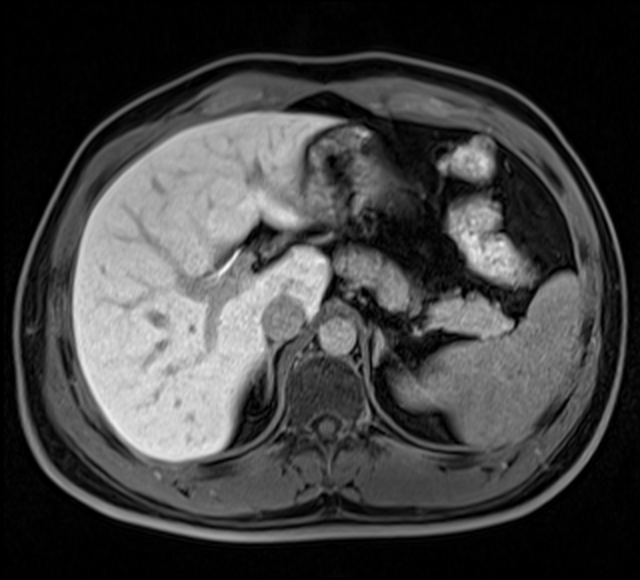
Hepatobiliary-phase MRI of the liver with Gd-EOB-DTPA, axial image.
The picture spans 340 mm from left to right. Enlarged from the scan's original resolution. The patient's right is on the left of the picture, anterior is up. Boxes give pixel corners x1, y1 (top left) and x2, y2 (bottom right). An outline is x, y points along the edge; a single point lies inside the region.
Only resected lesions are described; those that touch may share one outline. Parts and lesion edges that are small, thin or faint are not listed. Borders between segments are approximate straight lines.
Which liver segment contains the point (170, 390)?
Segment 7.
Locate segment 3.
Outline 254,112 317,114 333,120 331,125 314,131 301,146 293,189 287,196 287,205 295,214 293,223 276,223 264,213 260,152 248,115.
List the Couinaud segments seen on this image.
Segments 1, 3, 4, 7 and 8.
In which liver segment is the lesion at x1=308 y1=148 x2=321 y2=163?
Segment 3.
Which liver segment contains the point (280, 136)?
Segment 3.